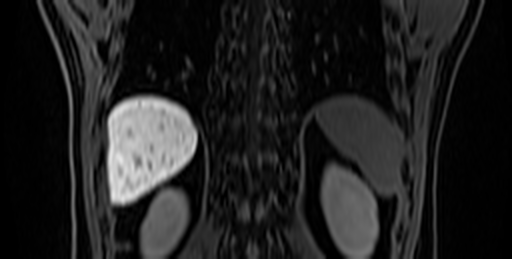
Liver MRI in the hepatobiliary phase after gadoxetic acid, coronal reformatted image.
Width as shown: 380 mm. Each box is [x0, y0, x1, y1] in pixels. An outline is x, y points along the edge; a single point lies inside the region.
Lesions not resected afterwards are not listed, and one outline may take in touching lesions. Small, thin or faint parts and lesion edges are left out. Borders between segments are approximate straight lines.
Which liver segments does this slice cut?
Segments 6 and 7.
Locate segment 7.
Outline 127,97 162,97 165,101 174,101 176,105 180,105 195,130 197,145 111,145 112,110.
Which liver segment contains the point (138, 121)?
Segment 7.
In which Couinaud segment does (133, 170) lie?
Segment 6.